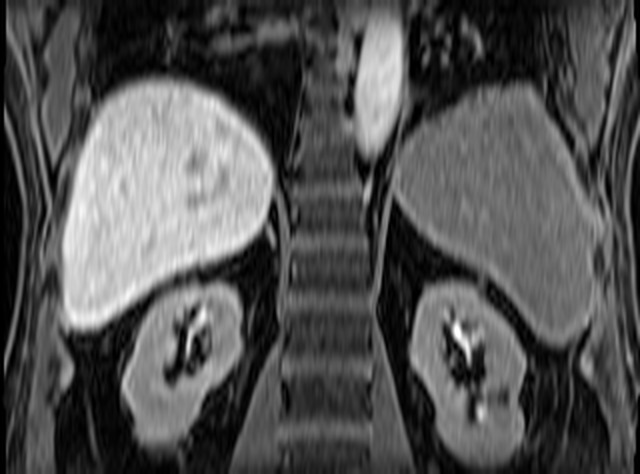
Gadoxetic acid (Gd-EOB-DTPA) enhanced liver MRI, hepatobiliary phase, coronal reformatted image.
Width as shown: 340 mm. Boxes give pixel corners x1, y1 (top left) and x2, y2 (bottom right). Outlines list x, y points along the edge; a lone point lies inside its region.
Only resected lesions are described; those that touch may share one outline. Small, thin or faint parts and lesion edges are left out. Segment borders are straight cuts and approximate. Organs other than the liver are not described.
Segment VI lies at (124, 236). Segment VII lies at (158, 129).